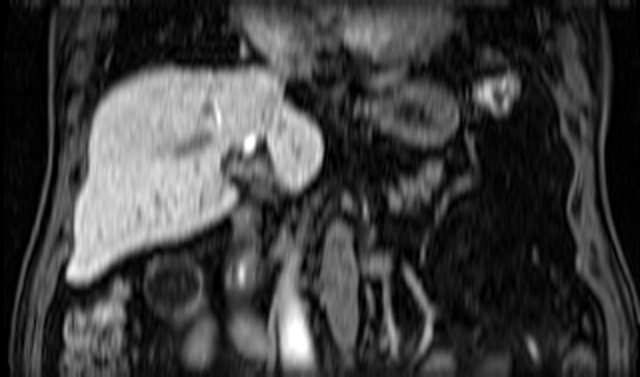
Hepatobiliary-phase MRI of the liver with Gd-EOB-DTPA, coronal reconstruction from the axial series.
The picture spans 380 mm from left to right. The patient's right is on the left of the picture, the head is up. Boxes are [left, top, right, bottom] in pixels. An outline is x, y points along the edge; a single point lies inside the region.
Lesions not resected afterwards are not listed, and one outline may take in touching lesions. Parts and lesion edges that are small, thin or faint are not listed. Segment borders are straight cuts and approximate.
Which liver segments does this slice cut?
Segments I, IV, V and VIII.
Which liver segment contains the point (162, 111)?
Segment VIII.
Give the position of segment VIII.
Outline 143,71 237,71 233,78 237,86 229,89 229,98 222,105 211,105 205,113 205,122 217,152 88,152 90,125 100,101 106,100 119,82 126,82 129,77 140,77.